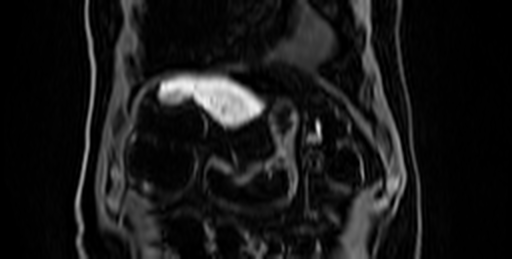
Gd-EOB-DTPA MRI, hepatobiliary phase, before liver resection, coronal reformatted image.
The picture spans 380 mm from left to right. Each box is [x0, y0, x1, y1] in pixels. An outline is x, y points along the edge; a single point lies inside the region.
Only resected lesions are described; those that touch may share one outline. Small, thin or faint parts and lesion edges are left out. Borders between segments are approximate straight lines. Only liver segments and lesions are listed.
Segment II lies at outline 196,77 226,77 241,88 195,88. Segment III occupies outline 196,89 246,89 261,102 261,108 241,124 222,124 202,104 198,104 194,96. Segment IV lies at outline 171,77 195,77 193,96 189,96 181,104 162,104 158,95 160,86. The lesion is seen at [158, 81, 189, 104], located in segment IV, longest diameter 23 mm here.